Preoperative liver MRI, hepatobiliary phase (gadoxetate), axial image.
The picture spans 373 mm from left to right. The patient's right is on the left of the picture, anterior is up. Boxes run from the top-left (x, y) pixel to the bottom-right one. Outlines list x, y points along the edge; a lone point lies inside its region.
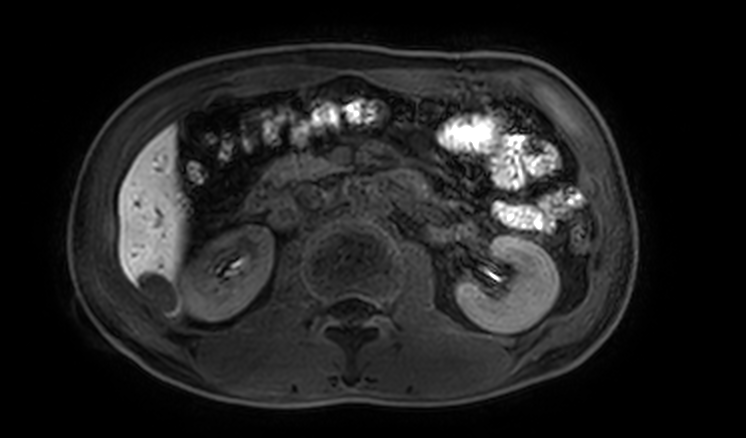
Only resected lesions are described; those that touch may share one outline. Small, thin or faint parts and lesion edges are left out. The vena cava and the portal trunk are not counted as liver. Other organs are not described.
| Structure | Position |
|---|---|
| liver | outline 172,124 181,124 177,191 185,229 179,244 179,269 173,278 181,300 181,315 166,319 146,305 142,292 128,279 120,261 120,184 140,146 |
| right paraspinal muscle group | outline 288,320 303,322 310,332 323,334 343,348 343,371 333,389 248,395 208,377 198,359 204,346 256,328 279,326 |
| left paraspinal muscle group | outline 408,328 459,332 495,342 513,357 497,379 467,393 390,393 364,385 358,346 |
| focal liver lesion | outline 144,272 157,272 173,284 177,294 177,307 173,311 164,313 156,305 153,297 148,297 138,289 138,278; measuring 24 mm on this slice; darker than the surrounding parenchyma |